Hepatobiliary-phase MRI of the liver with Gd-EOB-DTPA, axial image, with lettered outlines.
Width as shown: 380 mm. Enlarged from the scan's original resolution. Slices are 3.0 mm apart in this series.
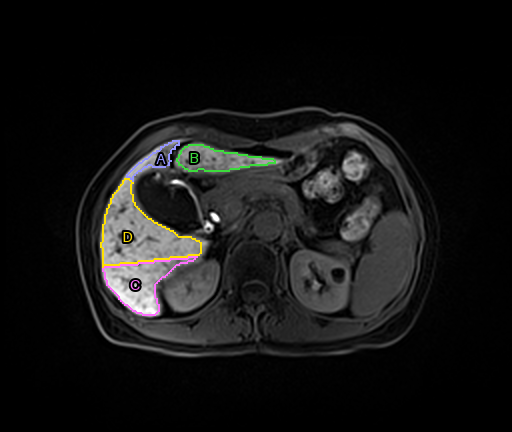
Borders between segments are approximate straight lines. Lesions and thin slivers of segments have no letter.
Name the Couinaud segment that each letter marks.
A: Couinaud segment IV
B: Couinaud segment III
C: Couinaud segment VI
D: Couinaud segment V